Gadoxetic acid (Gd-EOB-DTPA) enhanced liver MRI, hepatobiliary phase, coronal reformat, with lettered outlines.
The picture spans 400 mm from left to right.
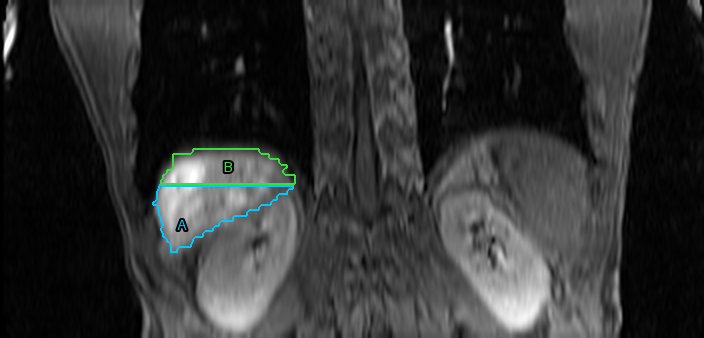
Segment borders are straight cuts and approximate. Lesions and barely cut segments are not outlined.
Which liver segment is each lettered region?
A: S6
B: S7